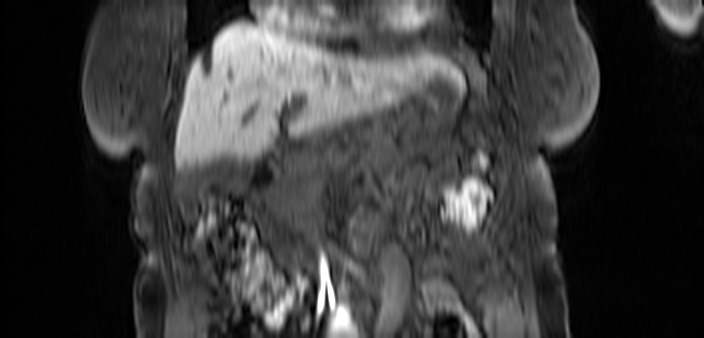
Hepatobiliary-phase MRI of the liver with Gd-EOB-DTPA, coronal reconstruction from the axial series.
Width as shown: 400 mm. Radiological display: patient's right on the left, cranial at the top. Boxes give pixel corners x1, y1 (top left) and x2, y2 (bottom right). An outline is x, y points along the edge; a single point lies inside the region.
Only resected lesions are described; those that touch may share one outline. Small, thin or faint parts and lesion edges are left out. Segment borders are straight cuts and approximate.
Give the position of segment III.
Outline 304,106 373,106 373,109 351,110 348,115 341,115 339,120 323,120 320,126 313,126 310,131 289,131 288,128 293,121 298,120.
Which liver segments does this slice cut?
Segments II, III, IV, V and VIII.
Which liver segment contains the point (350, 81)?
Segment II.
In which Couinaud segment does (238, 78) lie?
Segment VIII.
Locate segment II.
Outline 326,53 354,53 357,58 422,58 425,53 434,53 455,64 463,75 463,88 457,89 450,75 437,68 427,75 422,89 411,89 388,105 304,105 326,83.